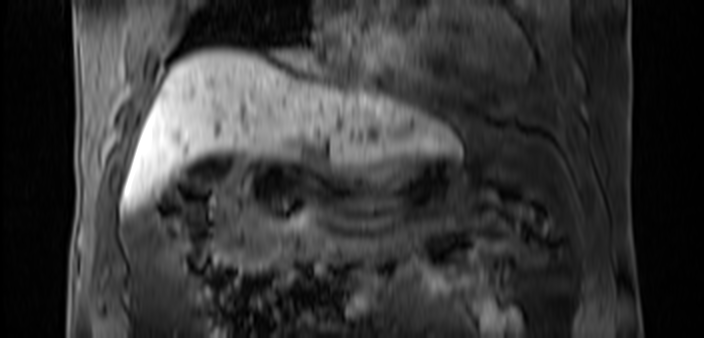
Liver MRI in the hepatobiliary phase after gadoxetic acid, coronal reconstruction from the axial series.
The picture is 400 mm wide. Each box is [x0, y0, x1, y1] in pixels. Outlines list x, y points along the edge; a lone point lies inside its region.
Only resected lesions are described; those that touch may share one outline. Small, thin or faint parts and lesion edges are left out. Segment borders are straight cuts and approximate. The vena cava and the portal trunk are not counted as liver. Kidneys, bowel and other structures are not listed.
Liver: outline 195,53 258,58 272,63 277,74 290,74 309,90 327,95 404,100 421,116 442,121 463,143 465,157 407,152 374,168 331,168 324,147 299,157 201,152 169,175 163,194 155,194 150,205 123,216 120,191 144,117 152,114 162,80.
No lesion that was later resected is cut by this slice.